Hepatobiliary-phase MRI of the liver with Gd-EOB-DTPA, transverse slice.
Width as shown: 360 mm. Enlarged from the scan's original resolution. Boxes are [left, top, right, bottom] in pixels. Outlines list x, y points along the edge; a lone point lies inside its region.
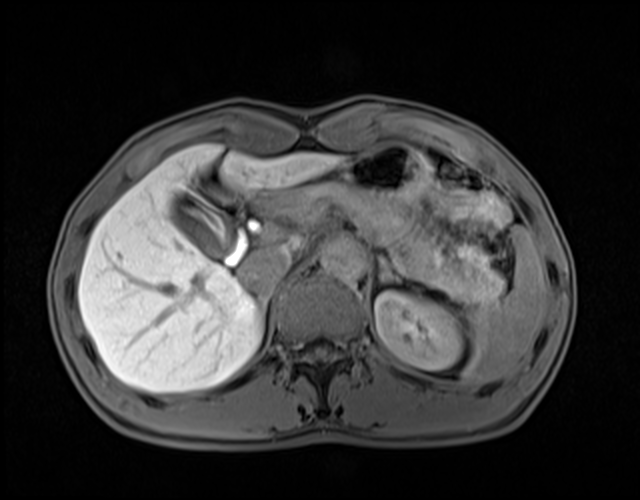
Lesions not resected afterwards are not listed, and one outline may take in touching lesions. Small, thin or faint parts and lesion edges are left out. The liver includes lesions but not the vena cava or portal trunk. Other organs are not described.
The liver occupies [76, 144, 261, 393] and [220, 148, 347, 195]. The spleen lies at outline 516,224 529,236 539,262 539,317 527,345 505,369 487,379 466,379 462,372 478,351 480,341 480,330 474,321 476,312 503,314 508,296 514,289 516,246 510,234.